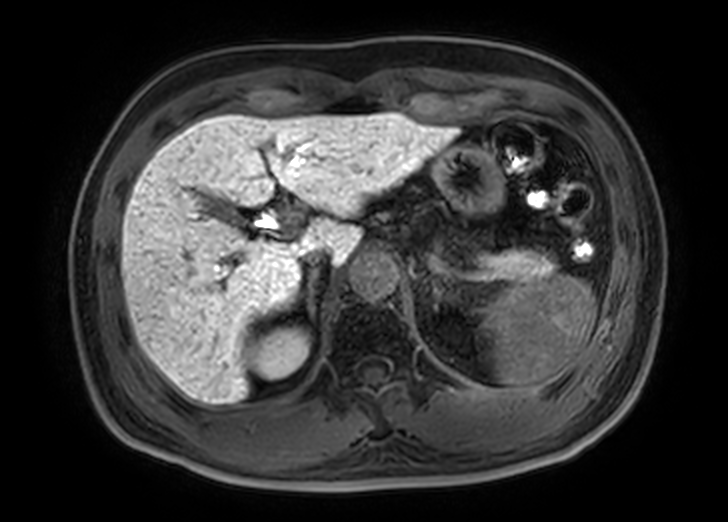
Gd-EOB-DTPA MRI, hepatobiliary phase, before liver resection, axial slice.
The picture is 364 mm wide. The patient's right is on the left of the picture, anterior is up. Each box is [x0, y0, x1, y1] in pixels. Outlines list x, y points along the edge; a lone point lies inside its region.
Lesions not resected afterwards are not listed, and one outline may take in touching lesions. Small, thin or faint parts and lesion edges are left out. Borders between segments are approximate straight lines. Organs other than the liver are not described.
Segment I lies at (340, 238). Segment III is seen at (333, 162). Segment IV lies at (225, 151). Segment V lies at (165, 230). Segment VI: (190, 323).